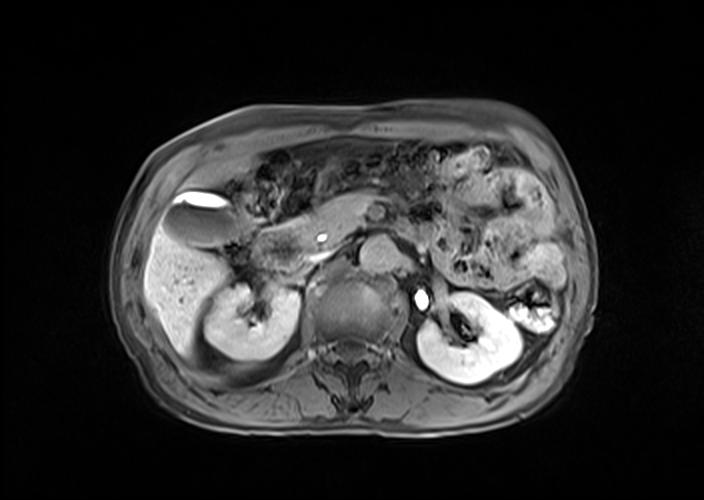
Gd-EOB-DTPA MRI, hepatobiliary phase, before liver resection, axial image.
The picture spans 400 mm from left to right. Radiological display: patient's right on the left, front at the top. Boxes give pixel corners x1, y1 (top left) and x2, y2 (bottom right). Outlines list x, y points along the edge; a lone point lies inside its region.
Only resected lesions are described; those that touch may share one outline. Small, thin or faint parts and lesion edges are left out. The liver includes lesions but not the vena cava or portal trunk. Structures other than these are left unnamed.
The liver is seen at outline 158,228 186,248 211,256 223,268 223,279 197,308 187,353 180,353 170,341 144,287 146,264 and point (215, 174). The right paraspinal muscle group (erector spinae) occupies outline 326,374 337,376 345,388 345,395 331,396 337,410 331,419 252,419 220,405 226,394 261,396 302,378 313,378 323,388 320,376. Left paraspinal muscle group (erector spinae): outline 364,374 373,374 377,389 382,392 388,389 388,376 397,374 400,378 425,384 430,392 479,394 485,398 487,407 473,415 447,421 370,417 368,410 372,398 360,395.